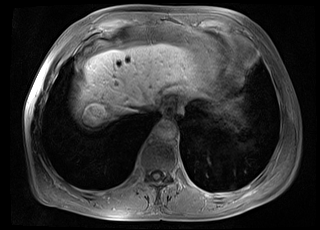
Hepatobiliary-phase MRI of the liver with Gd-EOB-DTPA, transverse slice.
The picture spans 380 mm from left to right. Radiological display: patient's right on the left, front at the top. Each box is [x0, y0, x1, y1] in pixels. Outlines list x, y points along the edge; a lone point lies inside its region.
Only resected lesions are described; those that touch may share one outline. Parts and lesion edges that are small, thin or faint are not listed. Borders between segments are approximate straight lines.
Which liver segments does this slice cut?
Segments II, IV, VII and VIII.
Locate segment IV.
Outline 156,44 162,44 162,59 158,88 153,96 145,99 133,87 109,51 124,50 135,46 148,46.
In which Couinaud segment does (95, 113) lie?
Segment VII.
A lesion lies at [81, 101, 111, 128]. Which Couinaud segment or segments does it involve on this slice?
Segment VII.
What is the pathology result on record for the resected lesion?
Hepatocellular carcinoma.